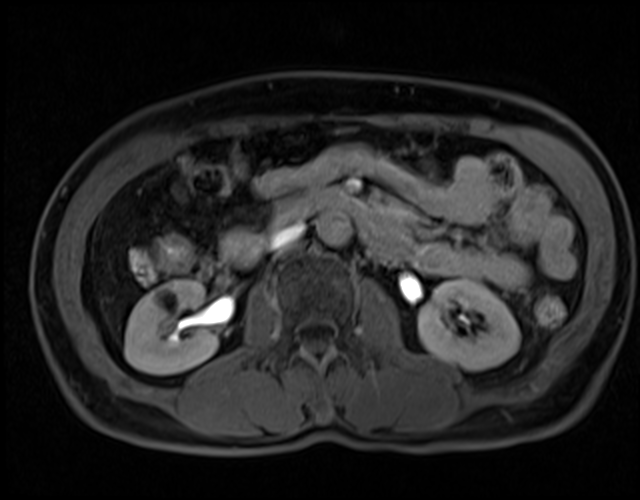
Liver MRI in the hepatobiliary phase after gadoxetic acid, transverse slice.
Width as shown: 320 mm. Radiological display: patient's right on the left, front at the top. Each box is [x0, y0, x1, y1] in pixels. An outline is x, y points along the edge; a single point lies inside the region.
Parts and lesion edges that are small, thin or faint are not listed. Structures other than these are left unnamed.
{"right paraspinal muscle group (erector spinae)": "[180, 368, 321, 437]", "left paraspinal muscle group (erector spinae)": "[330, 366, 459, 433]"}